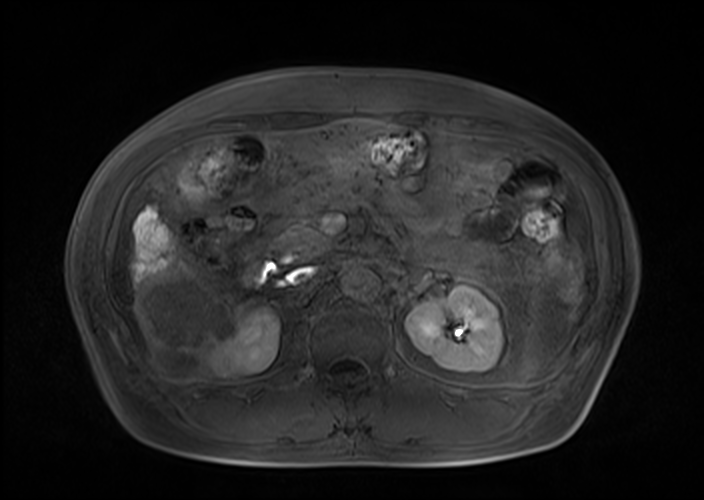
Preoperative liver MRI, hepatobiliary phase (gadoxetate), axial slice.
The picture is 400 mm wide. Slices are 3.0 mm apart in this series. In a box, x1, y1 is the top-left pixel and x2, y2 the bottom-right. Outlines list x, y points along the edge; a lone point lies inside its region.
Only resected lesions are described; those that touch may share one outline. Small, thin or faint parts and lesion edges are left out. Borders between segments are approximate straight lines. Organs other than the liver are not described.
{"S5": "outline 152,204 159,206 157,217 169,232 169,255 182,266 189,268 195,277 184,277 183,275 134,275 132,273 134,220 140,212 143,212", "S6": "outline 136,276 197,278 209,284 229,306 235,322 231,339 199,370 195,379 172,375 150,351 136,311", "lesion": "outline 160,272 185,272 209,284 233,314 233,333 220,339 197,371 189,375 172,375 166,369 158,348 146,339 136,311 140,288; lying in S6; longest diameter 61 mm here; hypointense to the surrounding liver"}